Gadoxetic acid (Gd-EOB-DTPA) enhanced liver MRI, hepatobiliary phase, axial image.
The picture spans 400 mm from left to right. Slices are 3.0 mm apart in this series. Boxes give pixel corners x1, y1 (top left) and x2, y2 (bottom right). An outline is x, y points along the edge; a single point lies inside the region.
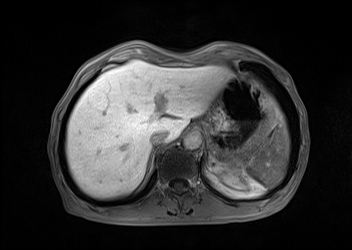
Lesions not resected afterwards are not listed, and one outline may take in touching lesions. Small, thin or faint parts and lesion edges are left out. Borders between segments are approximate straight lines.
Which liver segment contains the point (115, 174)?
Segment 7.
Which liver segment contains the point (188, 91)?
Segment 2.
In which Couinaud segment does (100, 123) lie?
Segment 8.
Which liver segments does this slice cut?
Segments 1, 2, 4, 7 and 8.